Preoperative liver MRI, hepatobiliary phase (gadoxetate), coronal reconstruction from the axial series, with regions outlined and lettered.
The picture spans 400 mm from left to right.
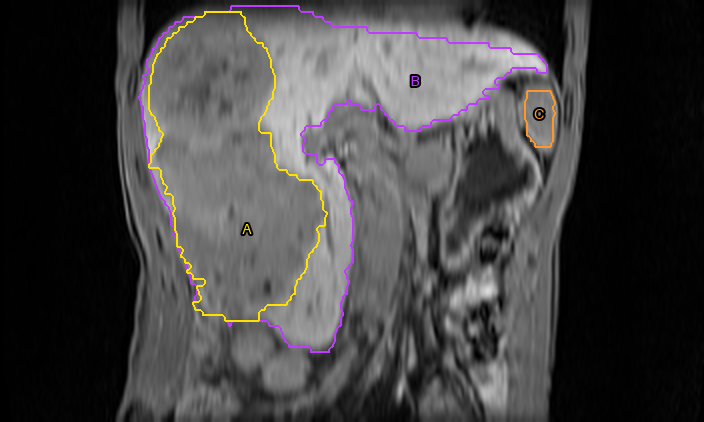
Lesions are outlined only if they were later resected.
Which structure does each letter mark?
A: hepatic lesion (later resected)
B: liver
C: spleen